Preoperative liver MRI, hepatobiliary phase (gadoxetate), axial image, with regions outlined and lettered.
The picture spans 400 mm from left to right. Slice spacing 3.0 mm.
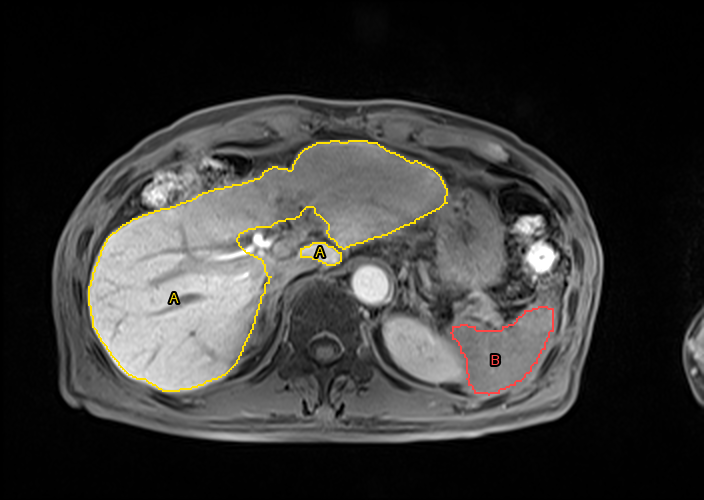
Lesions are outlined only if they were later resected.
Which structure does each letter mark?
A: liver
B: spleen